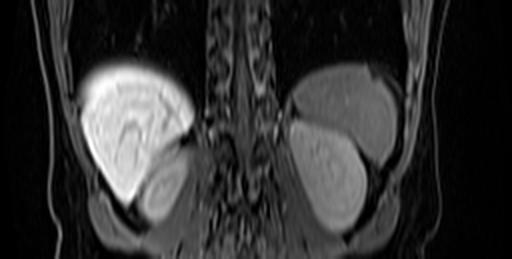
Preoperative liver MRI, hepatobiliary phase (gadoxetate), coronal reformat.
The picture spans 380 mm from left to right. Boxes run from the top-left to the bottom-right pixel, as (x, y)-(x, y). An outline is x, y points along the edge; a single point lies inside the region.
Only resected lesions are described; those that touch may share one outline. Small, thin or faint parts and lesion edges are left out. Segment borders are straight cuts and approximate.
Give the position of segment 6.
Outline (85, 109) (190, 109) (191, 120) (185, 132) (180, 133) (151, 163) (133, 197) (129, 201) (120, 201) (86, 140) (82, 124).
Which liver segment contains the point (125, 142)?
Segment 6.
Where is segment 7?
Outline (114, 65) (149, 69) (151, 73) (170, 81) (183, 94) (189, 108) (86, 108) (88, 86) (92, 78) (102, 69) (112, 69).
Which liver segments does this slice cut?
Segments 6 and 7.